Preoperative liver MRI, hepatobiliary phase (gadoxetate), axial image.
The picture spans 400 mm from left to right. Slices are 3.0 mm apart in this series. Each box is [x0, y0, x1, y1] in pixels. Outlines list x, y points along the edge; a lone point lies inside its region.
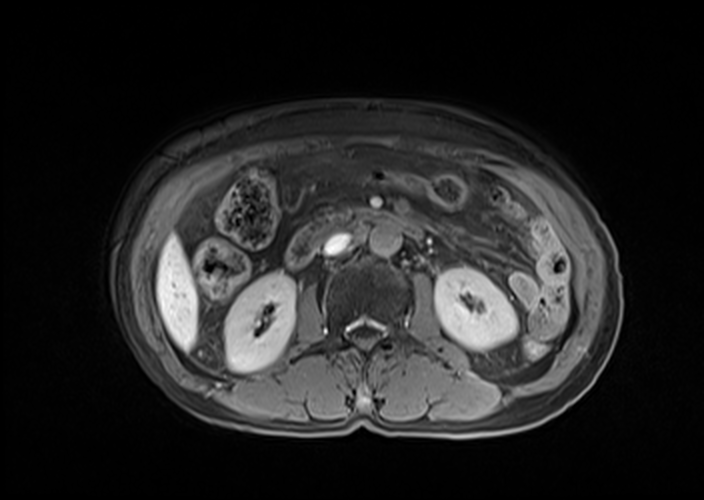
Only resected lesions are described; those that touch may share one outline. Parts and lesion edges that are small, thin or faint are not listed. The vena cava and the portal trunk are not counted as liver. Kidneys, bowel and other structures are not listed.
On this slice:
- Liver: [158, 238, 197, 347]
- Right paraspinal muscle group: [232, 356, 355, 419]
- Left paraspinal muscle group: [372, 356, 499, 419]
This slice passes through no resected lesion.